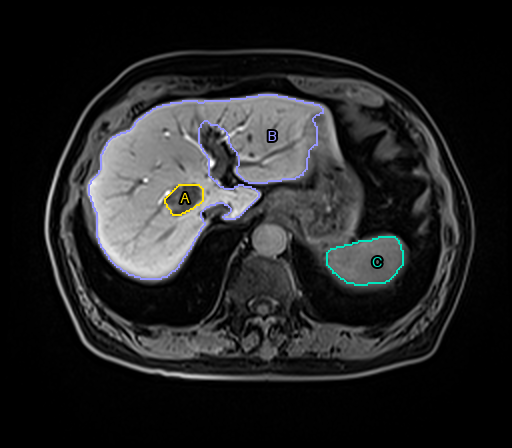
Preoperative liver MRI, hepatobiliary phase (gadoxetate), transverse slice, with lettered outlines.
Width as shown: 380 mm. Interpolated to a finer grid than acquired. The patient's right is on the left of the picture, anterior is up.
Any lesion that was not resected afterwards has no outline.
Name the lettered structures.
A: focal liver lesion (later resected)
B: liver
C: spleen